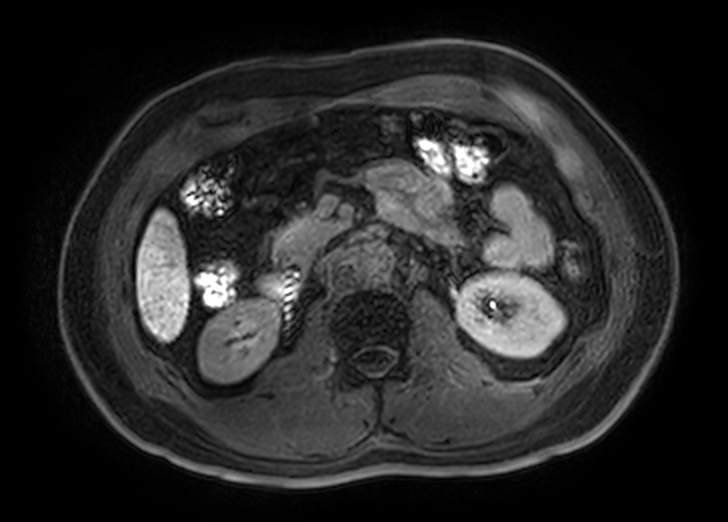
Preoperative liver MRI, hepatobiliary phase (gadoxetate), axial image.
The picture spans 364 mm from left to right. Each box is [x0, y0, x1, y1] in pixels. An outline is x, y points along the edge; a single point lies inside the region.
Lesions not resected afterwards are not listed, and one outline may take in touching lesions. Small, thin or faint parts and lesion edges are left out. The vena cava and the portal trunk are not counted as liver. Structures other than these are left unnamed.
{"liver": "[138, 210, 187, 339]", "right paraspinal muscle group (erector spinae)": "[210, 382, 369, 455]", "left paraspinal muscle group (erector spinae)": "[382, 382, 533, 443]"}
This slice passes through no resected lesion.